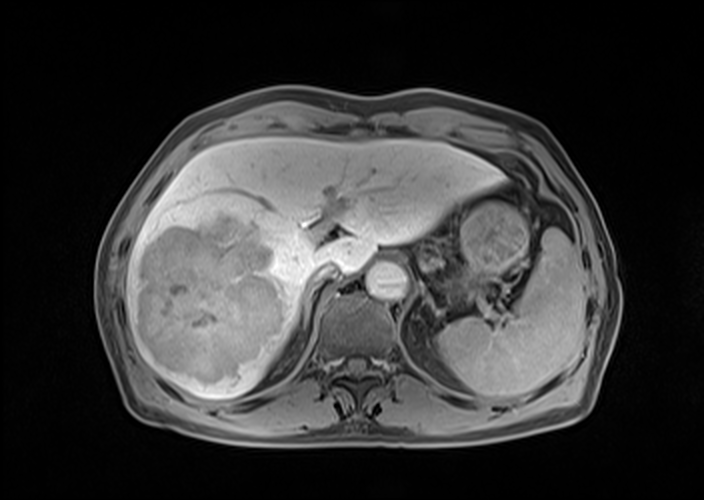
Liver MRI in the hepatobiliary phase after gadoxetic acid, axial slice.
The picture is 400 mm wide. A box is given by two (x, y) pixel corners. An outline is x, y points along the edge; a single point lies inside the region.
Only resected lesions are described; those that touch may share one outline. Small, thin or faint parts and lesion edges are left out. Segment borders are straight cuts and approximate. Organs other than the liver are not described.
S1 lies at (349, 253). S3: (395, 189). S4 is seen at (296, 177). S7 lies at (220, 352). S8 lies at (209, 241). The focal liver lesion lies at (134, 214)-(285, 385), located in S7 and S8, measuring 98 mm on this slice.